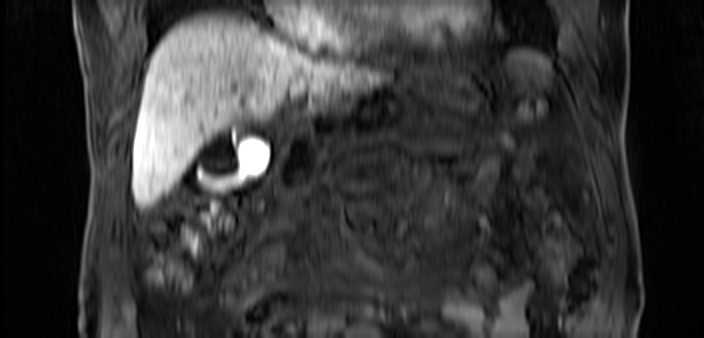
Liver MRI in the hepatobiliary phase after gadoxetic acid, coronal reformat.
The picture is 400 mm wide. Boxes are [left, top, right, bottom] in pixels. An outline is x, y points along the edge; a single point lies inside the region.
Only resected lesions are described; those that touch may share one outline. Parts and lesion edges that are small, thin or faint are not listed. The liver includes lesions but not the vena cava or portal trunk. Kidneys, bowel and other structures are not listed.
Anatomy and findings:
- Liver: outline 218,11 252,21 259,32 266,32 313,63 358,63 361,69 376,69 383,77 370,89 339,94 336,99 285,99 265,120 231,120 205,138 174,184 156,200 141,205 132,188 134,138 156,48 179,21 216,16
No resected lesion lies on this slice.